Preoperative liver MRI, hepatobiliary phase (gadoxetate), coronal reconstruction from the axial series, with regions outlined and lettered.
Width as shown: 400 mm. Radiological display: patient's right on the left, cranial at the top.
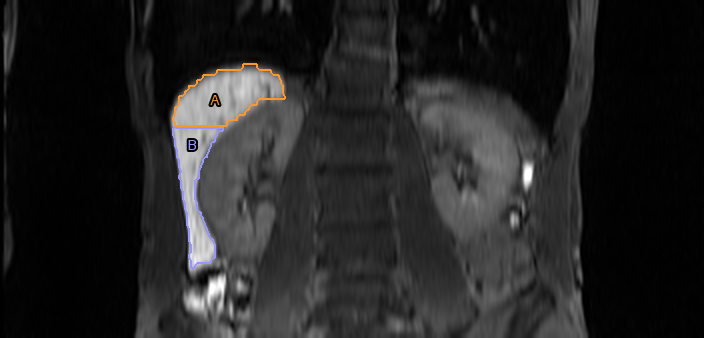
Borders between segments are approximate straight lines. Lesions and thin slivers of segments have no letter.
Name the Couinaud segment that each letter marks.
A: segment VII
B: segment VI